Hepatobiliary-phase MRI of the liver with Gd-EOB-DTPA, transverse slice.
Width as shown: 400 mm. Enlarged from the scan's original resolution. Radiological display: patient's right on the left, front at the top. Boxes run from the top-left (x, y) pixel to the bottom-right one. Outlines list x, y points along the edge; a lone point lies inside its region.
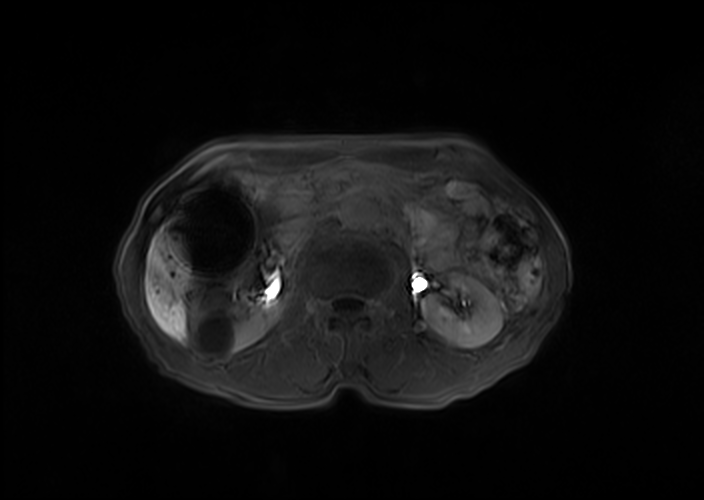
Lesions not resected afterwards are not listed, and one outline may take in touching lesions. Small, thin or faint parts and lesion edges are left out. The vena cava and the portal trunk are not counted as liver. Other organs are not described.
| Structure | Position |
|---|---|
| liver | outline 162,230 169,263 185,282 183,341 174,339 160,327 146,299 146,264 152,242 |
| right paraspinal muscle group | (279, 370) |
| left paraspinal muscle group | outline 364,338 381,338 386,346 398,338 413,338 444,350 471,354 477,365 469,375 437,393 408,393 401,387 382,385 372,377 358,353 |